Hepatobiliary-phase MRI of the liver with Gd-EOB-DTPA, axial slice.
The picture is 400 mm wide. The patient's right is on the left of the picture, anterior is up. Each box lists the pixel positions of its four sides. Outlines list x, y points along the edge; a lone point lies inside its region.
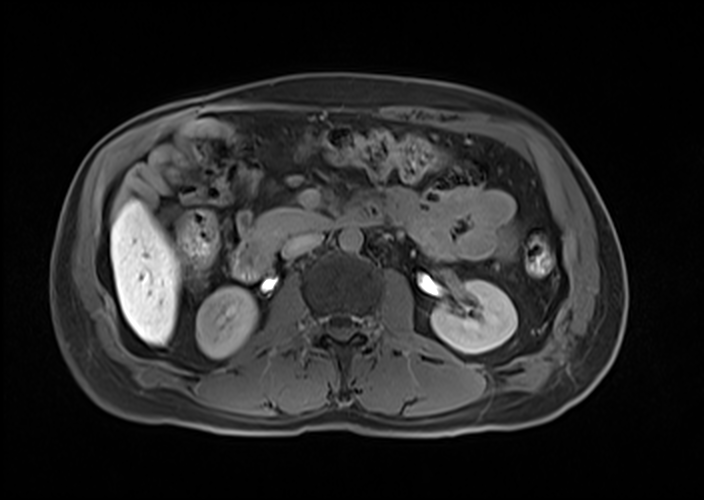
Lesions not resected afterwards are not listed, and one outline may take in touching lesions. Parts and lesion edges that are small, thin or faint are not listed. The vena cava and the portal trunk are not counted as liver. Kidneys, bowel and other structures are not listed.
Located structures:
- Liver: outline (128, 198) (137, 198) (141, 202) (161, 228) (175, 257) (179, 258) (181, 277) (177, 288) (177, 311) (165, 345) (144, 341) (130, 327) (120, 307) (110, 257) (110, 230)
- Right paraspinal musculature: outline (298, 352) (329, 362) (333, 368) (333, 391) (321, 407) (301, 413) (286, 413) (277, 407) (268, 407) (259, 413) (236, 413) (208, 403) (200, 393) (200, 386) (212, 376) (235, 374) (260, 360) (277, 360) (280, 356)
- Left paraspinal musculature: outline (384, 348) (396, 358) (419, 356) (430, 364) (475, 368) (485, 378) (483, 391) (467, 405) (445, 413) (408, 415) (404, 410) (418, 403) (415, 397) (404, 401) (397, 415) (368, 411) (354, 389) (352, 366) (358, 358) (377, 360)